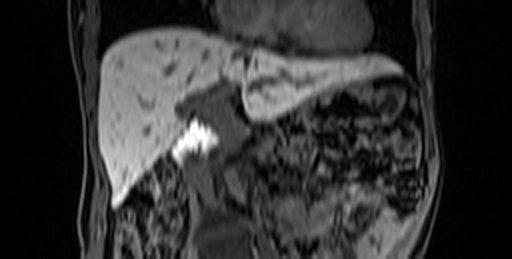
Hepatobiliary-phase MRI of the liver with Gd-EOB-DTPA, coronal reformatted image.
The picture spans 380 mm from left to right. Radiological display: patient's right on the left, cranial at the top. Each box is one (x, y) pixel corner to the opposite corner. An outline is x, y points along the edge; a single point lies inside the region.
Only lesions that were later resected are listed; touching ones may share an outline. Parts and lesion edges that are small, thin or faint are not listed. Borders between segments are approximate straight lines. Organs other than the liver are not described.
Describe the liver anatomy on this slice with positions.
Segment II (left lateral section, superior) lies at outline 242,49 265,49 275,57 295,57 297,61 322,61 324,57 389,57 401,71 333,84 302,100 244,100 240,84 244,67. Segment III (left lateral section, inferior): outline 244,101 297,101 297,104 281,112 279,116 271,116 269,120 252,120 244,112. Segment IV (left medial section): outline 236,45 239,45 243,53 241,79 239,84 228,84 228,61. Segment V (right anterior section, inferior) occupies outline 150,101 177,101 173,106 173,112 179,118 181,128 169,148 160,153 148,169 137,175 120,201 134,150 140,144 144,132 140,118 146,112 146,106. Segment VI (right posterior section, inferior) occupies outline 100,101 149,101 145,106 145,112 139,118 143,132 139,144 133,150 119,201 112,201 112,183 100,148. Segment VII (right posterior section, superior) occupies outline 169,24 191,31 163,61 163,71 157,78 151,100 100,100 100,69 108,49 131,32 167,28. Segment VIII (right anterior section, superior) is seen at outline 193,28 216,32 222,40 235,45 227,61 227,84 215,84 184,100 152,100 158,78 164,71 164,61 184,43.
No resected lesion lies on this slice.